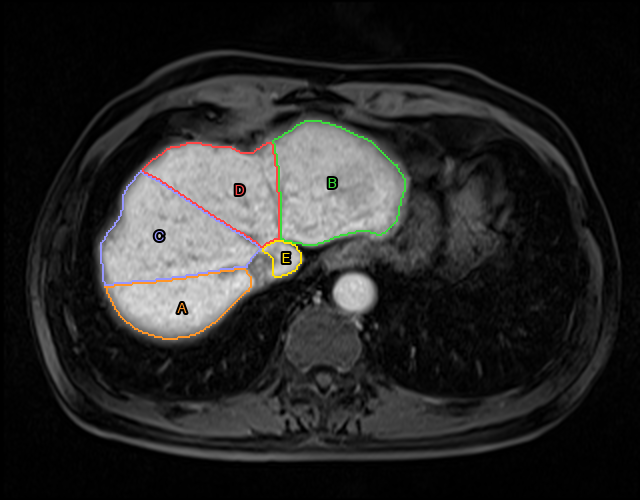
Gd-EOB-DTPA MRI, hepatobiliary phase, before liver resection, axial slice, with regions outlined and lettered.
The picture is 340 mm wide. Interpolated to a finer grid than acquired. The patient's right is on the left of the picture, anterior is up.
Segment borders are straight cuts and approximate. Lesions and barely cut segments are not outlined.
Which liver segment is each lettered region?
A: S7
B: S2
C: S8
D: S4
E: S1